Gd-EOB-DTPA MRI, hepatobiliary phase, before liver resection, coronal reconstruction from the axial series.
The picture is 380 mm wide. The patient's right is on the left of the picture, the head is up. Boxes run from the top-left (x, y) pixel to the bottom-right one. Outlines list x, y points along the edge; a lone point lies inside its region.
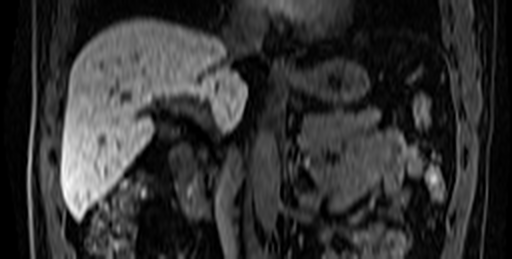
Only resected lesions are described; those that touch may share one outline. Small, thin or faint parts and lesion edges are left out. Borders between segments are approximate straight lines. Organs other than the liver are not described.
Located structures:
- Couinaud segment I: outline 226,65 231,69 237,69 247,86 245,108 237,124 233,124 231,128 222,128 220,124 216,124 212,116 212,106 202,96 206,86
- Couinaud segment IV: outline 211,36 214,40 218,40 219,43 223,45 223,51 225,53 223,63 225,67 222,68 212,80 209,80 210,65 212,63 210,59
- Couinaud segment V: outline 68,97 151,97 147,108 143,110 153,126 149,140 109,189 97,201 89,203 80,218 74,217 62,193 60,180 62,138
- Couinaud segment VIII: outline 131,16 156,16 168,24 182,24 184,28 192,28 209,37 209,83 201,96 198,92 183,92 180,96 68,96 72,65 88,41 111,24 119,24
This slice passes through no resected lesion.